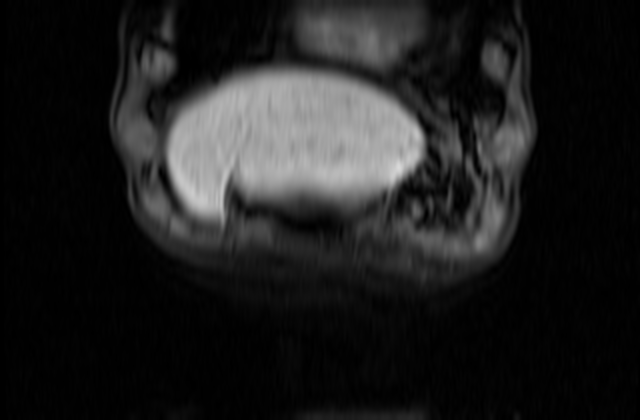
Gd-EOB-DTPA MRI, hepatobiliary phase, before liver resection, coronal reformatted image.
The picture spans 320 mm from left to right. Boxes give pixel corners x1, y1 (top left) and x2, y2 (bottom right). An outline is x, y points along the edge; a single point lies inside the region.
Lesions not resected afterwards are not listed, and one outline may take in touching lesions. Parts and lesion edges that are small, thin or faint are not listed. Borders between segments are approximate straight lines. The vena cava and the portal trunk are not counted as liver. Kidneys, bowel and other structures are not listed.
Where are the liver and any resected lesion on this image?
The liver is seen at outline 259,70 330,70 333,77 360,77 375,91 398,98 405,112 415,113 427,152 398,188 381,188 362,209 331,209 328,202 243,202 232,187 232,168 223,190 221,222 193,216 184,208 184,197 170,173 172,127 197,98 230,84 233,77 256,77.
No lesion that was later resected is cut by this slice.